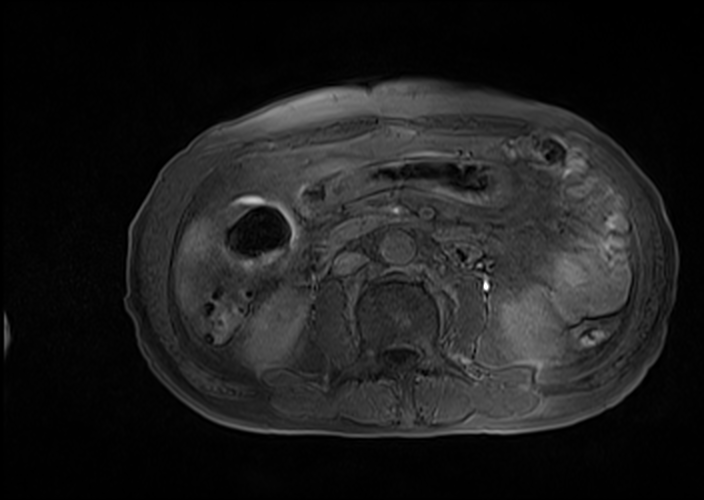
Preoperative liver MRI, hepatobiliary phase (gadoxetate), transverse slice.
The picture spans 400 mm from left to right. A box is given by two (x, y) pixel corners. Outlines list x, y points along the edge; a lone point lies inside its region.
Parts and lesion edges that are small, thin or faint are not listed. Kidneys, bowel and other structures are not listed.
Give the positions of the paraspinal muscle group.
The right paraspinal muscle group is seen at (352, 403). The left paraspinal muscle group is seen at (452, 399).